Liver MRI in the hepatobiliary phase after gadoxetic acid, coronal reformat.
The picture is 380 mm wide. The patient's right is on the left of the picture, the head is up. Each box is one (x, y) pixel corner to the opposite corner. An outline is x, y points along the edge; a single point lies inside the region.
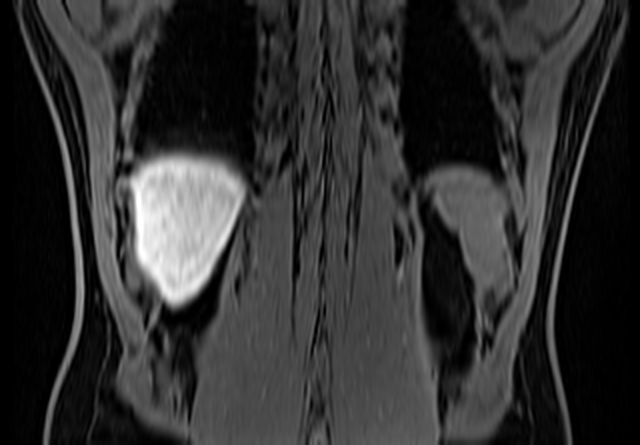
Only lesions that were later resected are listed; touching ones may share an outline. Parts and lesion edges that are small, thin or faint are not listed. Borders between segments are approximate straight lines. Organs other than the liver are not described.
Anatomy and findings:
- Segment VI: (179, 265)
- Segment VII: (178, 197)